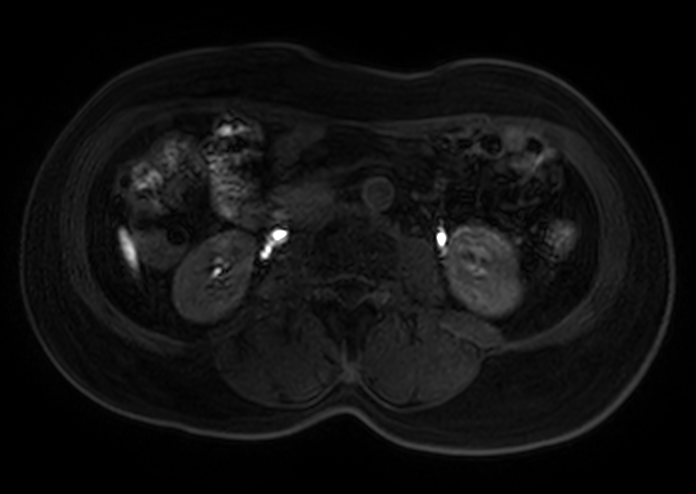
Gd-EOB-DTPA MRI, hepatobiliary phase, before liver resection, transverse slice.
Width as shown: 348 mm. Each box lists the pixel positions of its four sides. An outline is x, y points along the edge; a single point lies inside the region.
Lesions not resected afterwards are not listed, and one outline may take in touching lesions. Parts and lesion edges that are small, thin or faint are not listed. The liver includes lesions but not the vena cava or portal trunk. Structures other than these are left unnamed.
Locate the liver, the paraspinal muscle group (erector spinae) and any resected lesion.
The liver is seen at outline (122, 224) (125, 224) (125, 231) (135, 242) (133, 247) (135, 248) (135, 255) (137, 256) (137, 263) (139, 264) (139, 267) (135, 270) (137, 275) (128, 267) (124, 259) (124, 254) (120, 251) (118, 234) (120, 233) (120, 226). The right paraspinal muscle group (erector spinae) is seen at outline (302, 306) (313, 310) (337, 342) (339, 367) (335, 377) (309, 399) (274, 399) (271, 403) (248, 399) (220, 375) (220, 348) (228, 340) (241, 340) (246, 330) (274, 314) (283, 314) (283, 319) (289, 320). Left paraspinal muscle group (erector spinae): outline (386, 312) (395, 312) (412, 324) (425, 314) (440, 328) (473, 346) (475, 359) (463, 383) (441, 399) (417, 405) (396, 405) (382, 399) (380, 392) (374, 391) (364, 379) (364, 344) (366, 334) (384, 319).
No resected lesion lies on this slice.